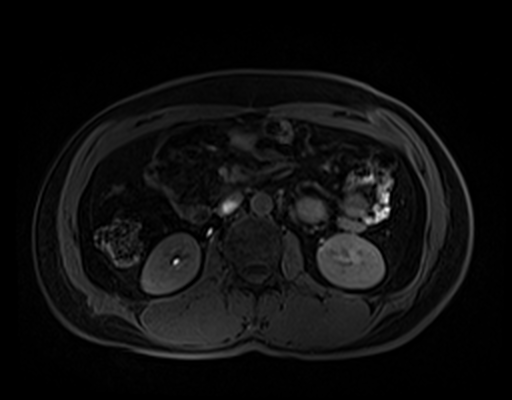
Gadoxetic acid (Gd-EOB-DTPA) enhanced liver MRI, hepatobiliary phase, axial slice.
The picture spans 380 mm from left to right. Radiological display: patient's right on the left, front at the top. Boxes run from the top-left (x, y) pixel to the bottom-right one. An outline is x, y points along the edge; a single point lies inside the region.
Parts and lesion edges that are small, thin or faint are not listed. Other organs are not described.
The right paraspinal muscle group lies at (140, 294) to (251, 347). The left paraspinal muscle group lies at (262, 294) to (369, 345).